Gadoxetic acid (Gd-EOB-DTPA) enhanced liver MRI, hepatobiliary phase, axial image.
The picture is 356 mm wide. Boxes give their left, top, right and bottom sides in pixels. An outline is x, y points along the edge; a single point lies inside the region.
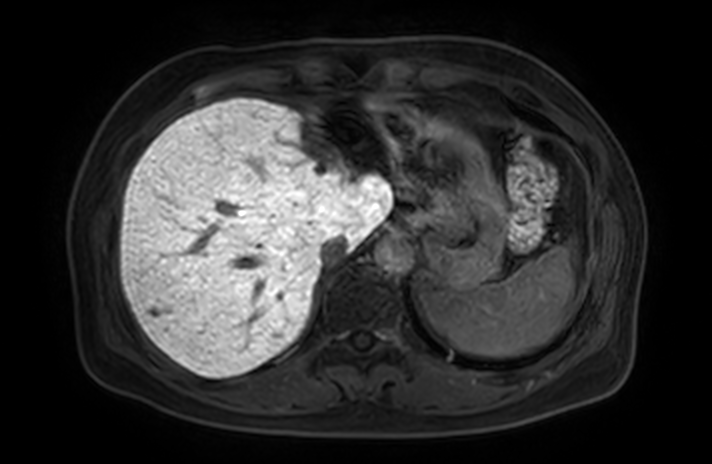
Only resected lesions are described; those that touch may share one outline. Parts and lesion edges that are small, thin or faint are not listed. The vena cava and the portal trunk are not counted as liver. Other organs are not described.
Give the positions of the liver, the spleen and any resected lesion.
The liver is seen at left=120, top=98, right=391, bottom=377. The spleen lies at left=422, top=242, right=575, bottom=353.
No resected lesion lies on this slice.